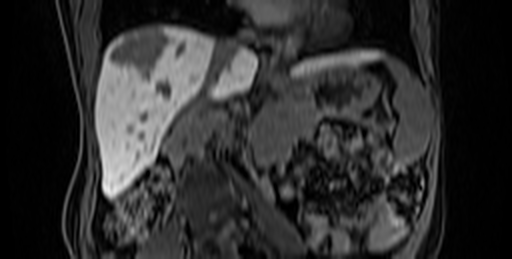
Hepatobiliary-phase MRI of the liver with Gd-EOB-DTPA, coronal reformat.
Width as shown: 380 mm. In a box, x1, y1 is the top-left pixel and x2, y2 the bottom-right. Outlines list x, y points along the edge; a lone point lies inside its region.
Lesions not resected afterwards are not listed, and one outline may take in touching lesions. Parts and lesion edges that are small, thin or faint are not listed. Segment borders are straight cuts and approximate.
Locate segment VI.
Outline 97,101 183,101 175,110 165,132 161,134 153,160 131,179 125,189 121,189 113,197 108,197 104,193 102,184 104,167 96,132.
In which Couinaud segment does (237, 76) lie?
Segment I.
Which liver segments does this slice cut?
Segments I, II, VI and VII.
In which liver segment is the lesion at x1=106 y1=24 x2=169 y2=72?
Segment VII.